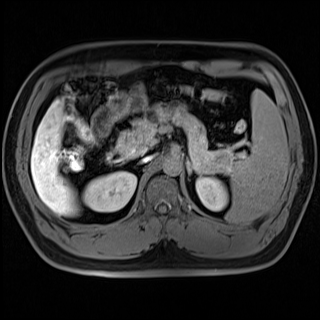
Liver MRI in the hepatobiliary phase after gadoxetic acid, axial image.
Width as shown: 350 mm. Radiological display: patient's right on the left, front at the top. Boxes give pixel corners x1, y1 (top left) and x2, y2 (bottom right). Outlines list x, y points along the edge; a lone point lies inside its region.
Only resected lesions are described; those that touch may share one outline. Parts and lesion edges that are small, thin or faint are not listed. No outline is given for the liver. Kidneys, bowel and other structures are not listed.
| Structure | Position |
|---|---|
| spleen | x1=226 y1=90 x2=287 y2=221 |
| right paraspinal muscle group (erector spinae) | x1=69 y1=219 x2=158 y2=258 |
| left paraspinal muscle group (erector spinae) | x1=168 y1=218 x2=259 y2=258 |